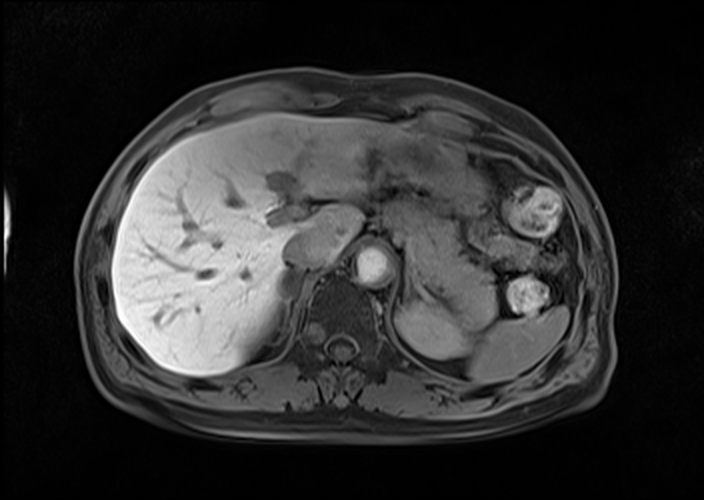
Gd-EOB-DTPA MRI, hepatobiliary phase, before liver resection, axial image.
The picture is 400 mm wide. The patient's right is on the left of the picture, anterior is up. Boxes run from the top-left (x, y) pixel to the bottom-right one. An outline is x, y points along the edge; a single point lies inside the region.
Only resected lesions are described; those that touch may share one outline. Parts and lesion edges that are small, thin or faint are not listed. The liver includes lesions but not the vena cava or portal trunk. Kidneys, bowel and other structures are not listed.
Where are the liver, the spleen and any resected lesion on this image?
The liver is seen at outline 258,112 371,118 397,129 365,148 363,183 345,197 314,197 300,185 299,173 289,176 290,222 349,202 363,214 361,229 321,265 308,265 302,232 291,234 279,309 245,361 217,375 168,371 118,321 112,254 122,214 146,170 166,150 190,134. Spleen: outline 556,308 565,310 569,321 539,359 512,371 507,377 484,379 476,375 476,354 482,351 488,334 493,334 502,322 543,318. Focal liver lesion: outline 334,204 351,208 359,221 349,241 337,250 331,261 321,265 308,265 300,236 322,212, measuring 40 mm on this slice.